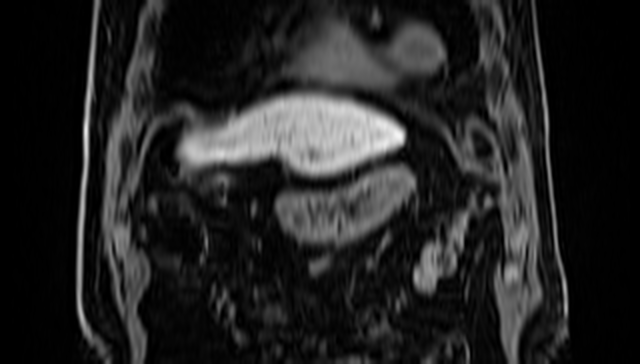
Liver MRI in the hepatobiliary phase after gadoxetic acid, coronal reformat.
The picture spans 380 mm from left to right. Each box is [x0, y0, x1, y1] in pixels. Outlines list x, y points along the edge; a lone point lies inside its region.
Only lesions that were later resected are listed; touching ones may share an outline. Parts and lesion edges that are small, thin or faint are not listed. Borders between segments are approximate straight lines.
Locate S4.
Outline 273,96 287,96 289,102 289,135 271,147 275,156 240,166 224,161 176,165 182,158 174,147 185,126 217,126.
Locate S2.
Outline 288,96 360,96 363,101 370,101 373,106 402,121 407,140 287,141 286,137 290,135.
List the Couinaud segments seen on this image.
S2, S3 and S4.
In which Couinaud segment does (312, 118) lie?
S2.